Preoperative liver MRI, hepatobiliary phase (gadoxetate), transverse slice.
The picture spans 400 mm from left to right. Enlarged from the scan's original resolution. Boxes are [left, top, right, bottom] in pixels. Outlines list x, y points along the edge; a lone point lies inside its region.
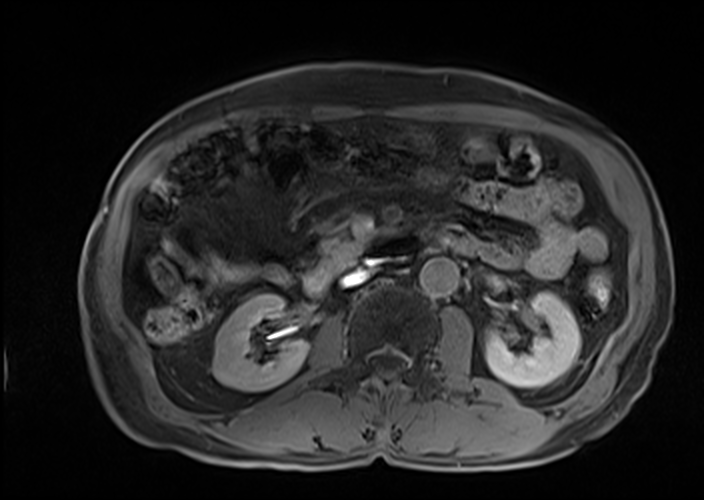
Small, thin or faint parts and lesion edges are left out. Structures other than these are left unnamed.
Right back muscle group (paraspinal): [226, 390, 373, 453]. Left back muscle group (paraspinal): [388, 398, 543, 455].